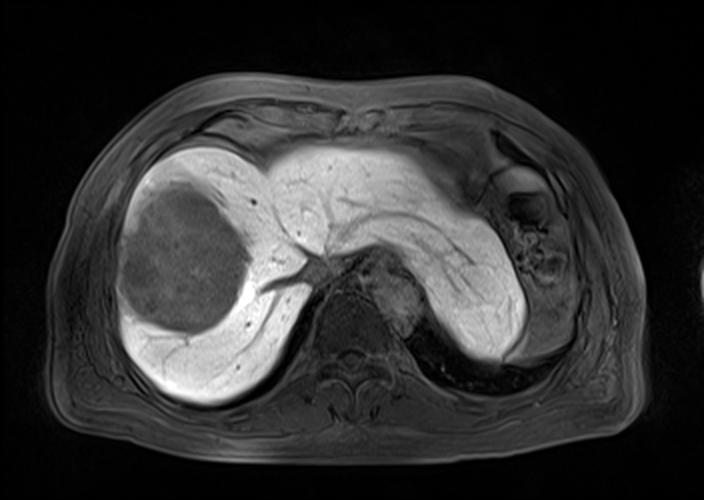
Preoperative liver MRI, hepatobiliary phase (gadoxetate), transverse slice.
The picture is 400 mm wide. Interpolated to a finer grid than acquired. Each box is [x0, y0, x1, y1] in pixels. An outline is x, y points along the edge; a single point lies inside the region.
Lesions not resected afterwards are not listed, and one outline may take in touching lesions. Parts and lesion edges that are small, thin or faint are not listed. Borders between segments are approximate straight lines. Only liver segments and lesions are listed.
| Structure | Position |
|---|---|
| segment 2 | outline 398,156 413,162 435,193 456,214 487,224 501,244 525,304 523,325 505,353 482,359 464,353 454,343 448,328 432,307 428,286 410,267 399,245 376,241 334,253 |
| segment 4 | outline 192,148 219,148 239,156 258,170 265,170 284,156 304,148 389,152 397,157 335,251 304,251 304,255 152,169 162,160 |
| segment 7 | outline 298,282 311,284 311,289 269,371 253,385 223,399 196,401 164,391 134,361 120,333 120,324 274,284 |
| segment 8 | outline 150,170 163,174 301,252 305,263 293,275 273,285 120,323 120,300 116,291 118,240 132,196 |
| liver lesion | [118, 178, 249, 333]; lying in segment 8, partly also segment 7; measuring 90 mm on this slice; hypointense relative to the liver |